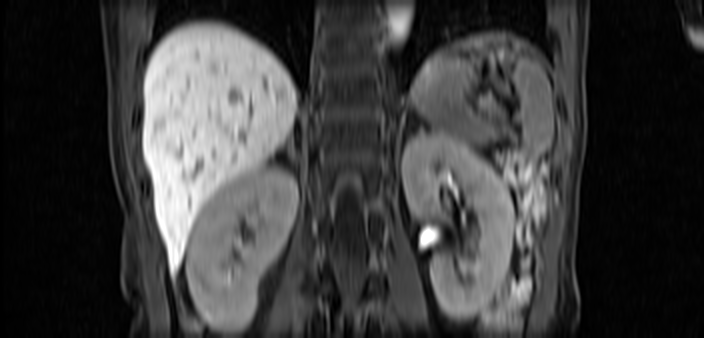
Gd-EOB-DTPA MRI, hepatobiliary phase, before liver resection, coronal reconstruction from the axial series.
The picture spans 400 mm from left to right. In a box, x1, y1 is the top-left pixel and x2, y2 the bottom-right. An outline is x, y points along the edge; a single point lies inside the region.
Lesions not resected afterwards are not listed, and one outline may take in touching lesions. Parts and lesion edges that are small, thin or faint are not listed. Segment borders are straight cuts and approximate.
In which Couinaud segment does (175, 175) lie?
Segment V.
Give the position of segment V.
Outline 144,153 197,153 199,209 187,233 185,252 174,279 170,278 168,249 156,220 154,180 144,162.
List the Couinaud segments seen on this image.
Segments V, VI, VII and VIII.